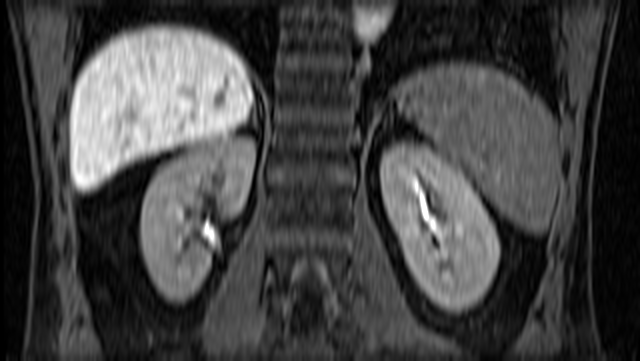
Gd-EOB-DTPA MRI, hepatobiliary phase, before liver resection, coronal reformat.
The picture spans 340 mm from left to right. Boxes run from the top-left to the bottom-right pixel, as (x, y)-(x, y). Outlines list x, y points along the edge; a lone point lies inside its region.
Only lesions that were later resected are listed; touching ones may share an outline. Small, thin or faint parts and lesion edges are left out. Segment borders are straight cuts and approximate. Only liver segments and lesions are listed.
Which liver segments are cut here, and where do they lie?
S6 lies at (101, 142). S7 lies at (160, 69).